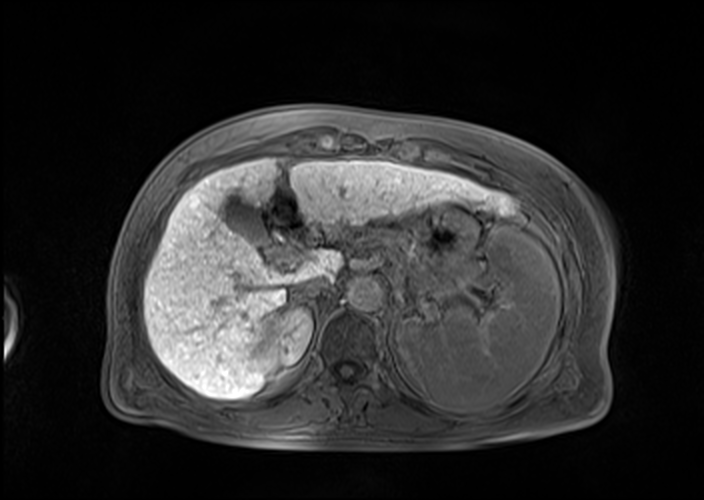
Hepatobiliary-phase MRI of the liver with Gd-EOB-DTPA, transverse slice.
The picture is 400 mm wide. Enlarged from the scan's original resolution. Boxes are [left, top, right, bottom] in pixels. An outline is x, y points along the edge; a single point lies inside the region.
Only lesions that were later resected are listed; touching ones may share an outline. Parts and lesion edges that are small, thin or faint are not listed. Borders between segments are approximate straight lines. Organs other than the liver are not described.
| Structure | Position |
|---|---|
| segment 1 | outline 320,248 333,248 333,251 341,254 343,258 341,269 337,270 337,275 331,281 327,277 314,277 307,281 286,281 286,276 291,274 292,270 297,268 304,258 307,258 314,250 |
| segment 3 | outline 300,160 379,160 433,166 507,192 519,205 511,215 500,215 473,203 446,201 363,225 316,225 300,213 298,196 290,185 290,168 |
| segment 4 | outline 260,160 273,160 273,163 279,166 275,195 263,203 246,203 234,197 218,209 213,203 192,193 192,188 199,184 204,176 224,168 |
| segment 5 | outline 190,192 213,204 225,227 257,248 265,267 285,281 144,309 144,288 150,264 178,202 |
| segment 6 | outline 282,282 285,288 283,303 265,314 251,342 251,353 263,372 263,385 255,393 241,399 210,397 186,385 158,359 148,337 144,310 |